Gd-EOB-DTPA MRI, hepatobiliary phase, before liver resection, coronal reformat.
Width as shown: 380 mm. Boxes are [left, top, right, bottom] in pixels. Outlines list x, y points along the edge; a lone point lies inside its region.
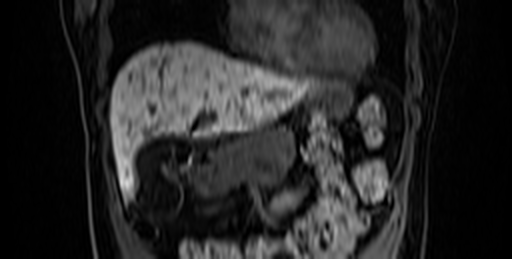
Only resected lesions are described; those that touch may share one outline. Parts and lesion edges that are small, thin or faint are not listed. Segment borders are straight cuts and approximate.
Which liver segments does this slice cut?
Segments II, III, IV, V and VIII.
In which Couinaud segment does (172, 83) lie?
Segment IV (left medial section).